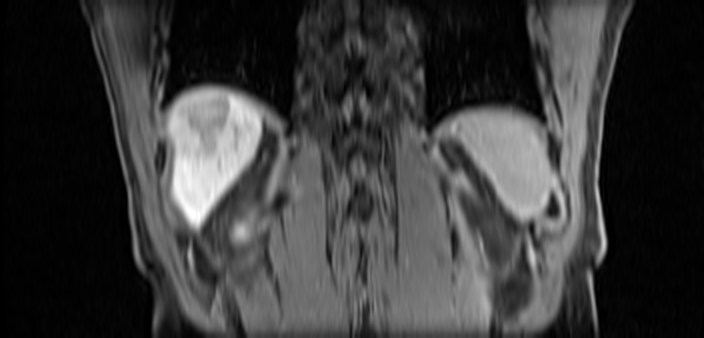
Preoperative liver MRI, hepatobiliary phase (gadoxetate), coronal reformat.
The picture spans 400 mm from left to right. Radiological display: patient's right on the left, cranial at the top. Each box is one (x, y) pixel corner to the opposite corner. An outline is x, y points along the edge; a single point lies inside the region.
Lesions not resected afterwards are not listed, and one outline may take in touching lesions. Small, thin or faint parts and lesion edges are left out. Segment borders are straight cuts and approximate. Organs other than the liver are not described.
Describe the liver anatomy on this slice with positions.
Segment 6 lies at (200, 179). Segment 7: (209, 120).